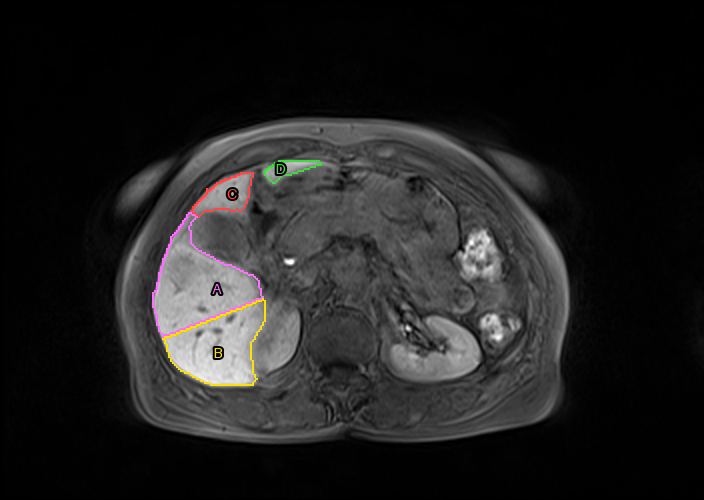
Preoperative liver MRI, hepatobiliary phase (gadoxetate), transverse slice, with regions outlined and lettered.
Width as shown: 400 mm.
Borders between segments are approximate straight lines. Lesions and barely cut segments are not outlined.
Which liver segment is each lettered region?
A: segment 5
B: segment 6
C: segment 4
D: segment 3